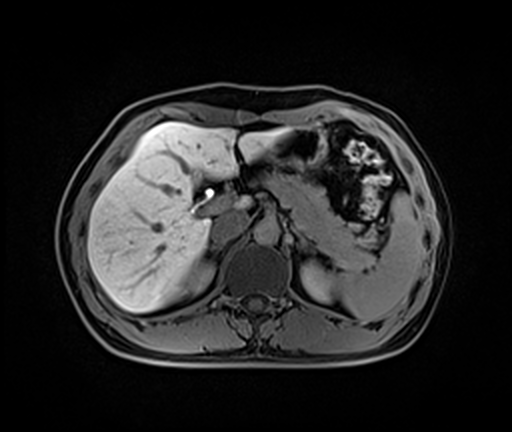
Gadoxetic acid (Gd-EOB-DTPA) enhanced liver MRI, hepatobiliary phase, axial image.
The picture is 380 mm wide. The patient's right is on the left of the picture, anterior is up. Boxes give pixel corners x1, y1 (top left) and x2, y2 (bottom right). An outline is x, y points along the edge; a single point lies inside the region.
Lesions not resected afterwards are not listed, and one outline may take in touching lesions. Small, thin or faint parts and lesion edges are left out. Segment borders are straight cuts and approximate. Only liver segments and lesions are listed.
{"S3": "(251, 144)", "S4": "(210, 150)", "S5": "(154, 188)", "S6": "(141, 267)"}
No lesion that was later resected is cut by this slice.